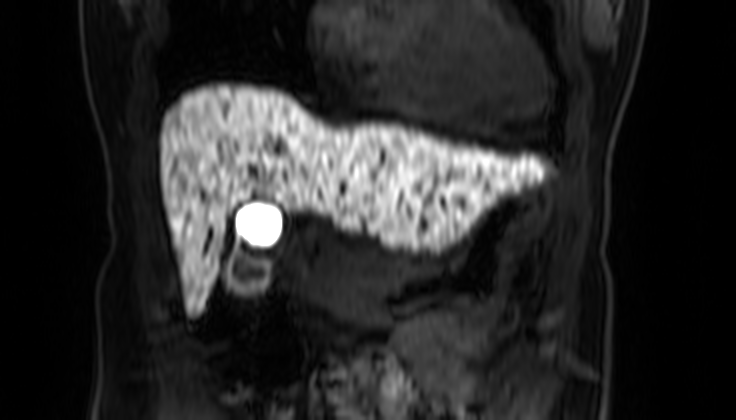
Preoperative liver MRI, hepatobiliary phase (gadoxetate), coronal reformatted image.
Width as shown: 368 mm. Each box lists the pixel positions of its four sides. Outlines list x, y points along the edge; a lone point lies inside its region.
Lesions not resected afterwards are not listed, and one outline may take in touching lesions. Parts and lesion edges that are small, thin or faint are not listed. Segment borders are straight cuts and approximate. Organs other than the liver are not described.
S2 is seen at left=332, top=120, right=543, bottom=171. S3 occupies left=310, top=172, right=543, bottom=247. S4 occupies left=238, top=88, right=333, bottom=211. S5 is seen at left=166, top=184, right=239, bottom=315. S8 occupies left=160, top=84, right=253, bottom=183.